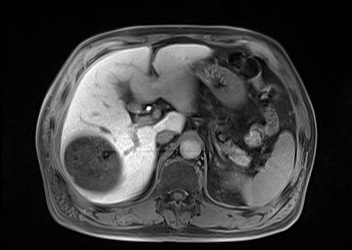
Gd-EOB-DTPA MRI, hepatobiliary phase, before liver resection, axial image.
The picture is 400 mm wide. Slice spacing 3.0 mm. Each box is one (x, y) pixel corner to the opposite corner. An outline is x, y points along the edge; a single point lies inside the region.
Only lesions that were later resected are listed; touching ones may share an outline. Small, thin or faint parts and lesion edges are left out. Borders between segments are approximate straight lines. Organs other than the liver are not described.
Findings:
- S1: (154, 111) to (183, 131)
- S3: (153, 44) to (210, 111)
- S4: outline 140,47 146,47 149,50 147,72 151,77 154,78 156,94 156,97 151,100 142,100 138,98 127,82 118,82 101,62 102,59 114,52
- S5: outline 99,61 117,81 115,86 118,97 129,116 131,124 135,128 153,127 156,132 154,140 62,140 65,120 76,90 86,73
- S6: (61, 141) to (154, 203)
- Focal liver lesion: (63, 133) to (124, 194); lying in S6; longest diameter 81 mm here; hypointense to the surrounding liver